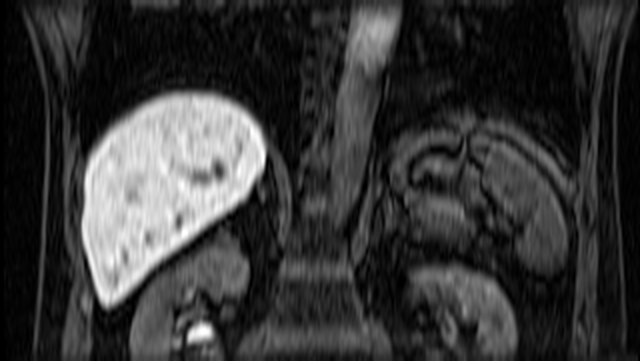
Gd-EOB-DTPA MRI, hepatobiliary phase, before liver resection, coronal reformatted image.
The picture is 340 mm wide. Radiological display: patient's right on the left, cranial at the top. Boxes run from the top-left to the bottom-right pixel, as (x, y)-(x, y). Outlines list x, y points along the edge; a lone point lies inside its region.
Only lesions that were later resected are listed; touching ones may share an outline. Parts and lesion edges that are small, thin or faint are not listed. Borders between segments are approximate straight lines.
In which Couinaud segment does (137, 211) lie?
Segment VI.
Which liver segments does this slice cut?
Segments VI and VII.